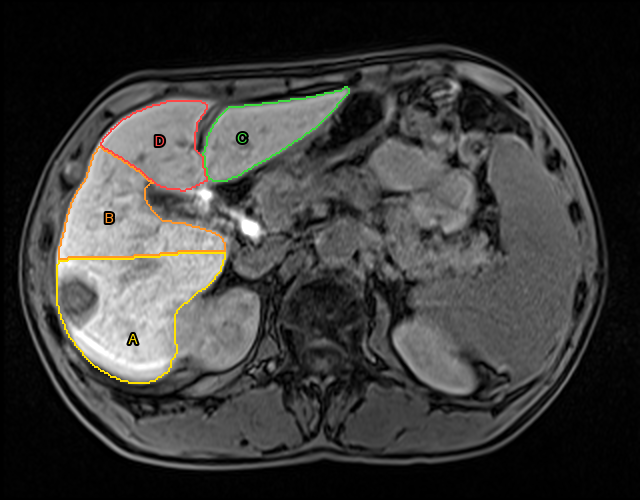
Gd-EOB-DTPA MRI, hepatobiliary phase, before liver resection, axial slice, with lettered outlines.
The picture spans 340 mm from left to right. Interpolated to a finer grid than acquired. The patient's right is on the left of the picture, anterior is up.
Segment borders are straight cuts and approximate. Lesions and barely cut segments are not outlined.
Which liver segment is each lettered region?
A: segment VI
B: segment V
C: segment III
D: segment IV